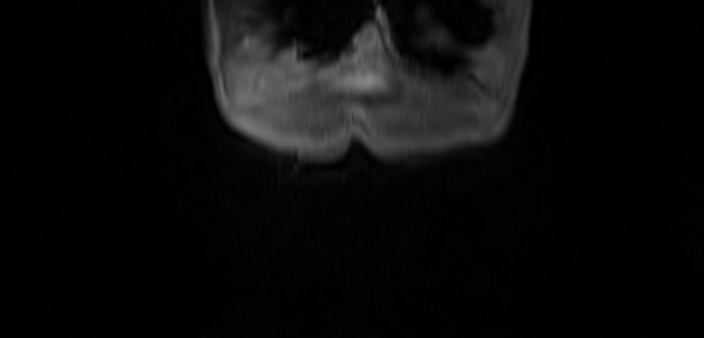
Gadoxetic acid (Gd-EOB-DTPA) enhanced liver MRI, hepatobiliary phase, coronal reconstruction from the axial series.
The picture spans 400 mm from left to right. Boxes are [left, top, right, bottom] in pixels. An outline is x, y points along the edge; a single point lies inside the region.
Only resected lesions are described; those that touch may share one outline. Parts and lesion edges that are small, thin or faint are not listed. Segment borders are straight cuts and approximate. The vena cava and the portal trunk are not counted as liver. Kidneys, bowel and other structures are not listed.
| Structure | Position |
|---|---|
| liver | (357, 79) |
No resected lesion lies on this slice.